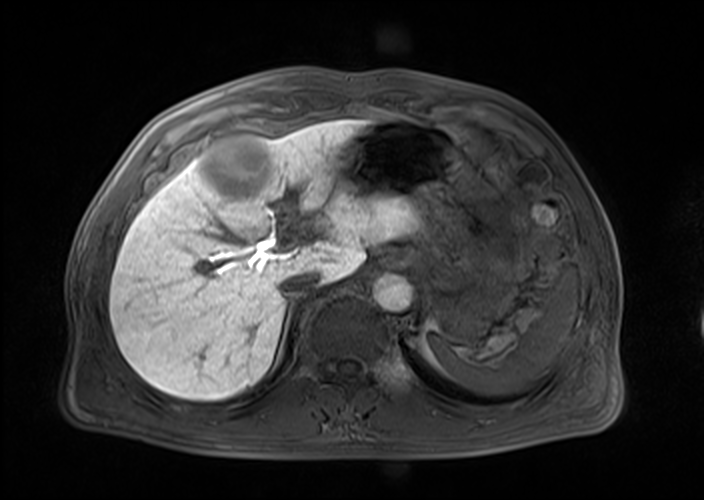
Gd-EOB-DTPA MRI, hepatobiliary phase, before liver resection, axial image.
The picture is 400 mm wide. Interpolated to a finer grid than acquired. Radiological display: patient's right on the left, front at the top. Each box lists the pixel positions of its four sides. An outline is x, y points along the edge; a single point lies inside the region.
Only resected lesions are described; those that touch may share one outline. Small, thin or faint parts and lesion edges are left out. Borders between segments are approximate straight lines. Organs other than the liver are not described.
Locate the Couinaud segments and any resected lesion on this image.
Segment I (caudate lobe) lies at (332, 260). Segment III (left lateral section, inferior) lies at (312, 151). Segment IV (left medial section): (233, 184). Segment VII (right posterior section, superior) is seen at (211, 354). Segment VIII (right anterior section, superior) lies at (174, 262). The lesion lies at left=194, top=136, right=279, bottom=197, located in segment IV, longest diameter 49 mm here, hypointense relative to the liver.